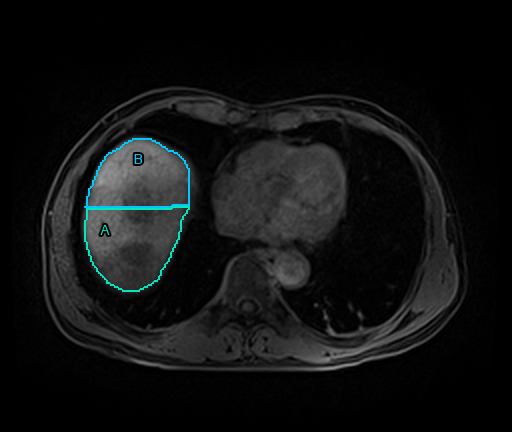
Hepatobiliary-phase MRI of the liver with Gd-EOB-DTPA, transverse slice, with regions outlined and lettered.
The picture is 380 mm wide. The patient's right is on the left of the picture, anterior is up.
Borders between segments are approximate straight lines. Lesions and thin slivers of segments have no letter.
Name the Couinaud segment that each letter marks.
A: S7
B: S8